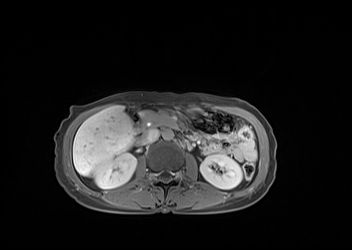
Gd-EOB-DTPA MRI, hepatobiliary phase, before liver resection, axial image.
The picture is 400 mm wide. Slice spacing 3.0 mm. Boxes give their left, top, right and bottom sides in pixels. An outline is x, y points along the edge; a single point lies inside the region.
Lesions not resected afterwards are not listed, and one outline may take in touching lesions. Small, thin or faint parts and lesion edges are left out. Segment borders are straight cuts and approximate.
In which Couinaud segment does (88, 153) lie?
Segment VI.
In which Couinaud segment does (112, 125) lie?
Segment V.
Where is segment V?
Outline (113, 106) (121, 106) (131, 123) (132, 142) (128, 148) (78, 132) (78, 130) (87, 119).
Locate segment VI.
Outline (77, 133) (127, 149) (113, 156) (106, 162) (100, 164) (88, 175) (82, 175) (75, 168) (73, 162) (73, 143).
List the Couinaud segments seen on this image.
Segments V and VI.